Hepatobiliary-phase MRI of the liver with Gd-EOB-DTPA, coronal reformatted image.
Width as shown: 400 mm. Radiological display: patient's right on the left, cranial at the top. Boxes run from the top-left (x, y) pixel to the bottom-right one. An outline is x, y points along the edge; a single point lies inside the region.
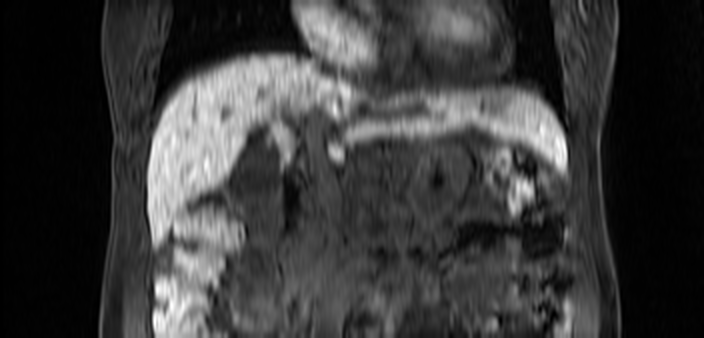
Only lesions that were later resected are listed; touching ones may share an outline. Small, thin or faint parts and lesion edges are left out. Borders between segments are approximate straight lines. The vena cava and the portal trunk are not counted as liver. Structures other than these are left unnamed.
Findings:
- Liver: outline 241,53 280,53 291,63 310,63 317,74 355,85 363,98 352,115 283,110 277,120 293,138 293,162 278,162 284,154 278,151 274,136 247,136 225,178 189,194 171,217 165,241 153,247 148,165 168,101 193,74 204,74 and outline 502,85 532,90 553,112 565,138 564,173 559,173 538,147 529,142 505,142 482,126 457,126 440,136 355,136 352,142 346,141 345,127 354,127 363,116 378,116 382,101 393,95 418,95 421,90 500,90
No lesion that was later resected is cut by this slice.